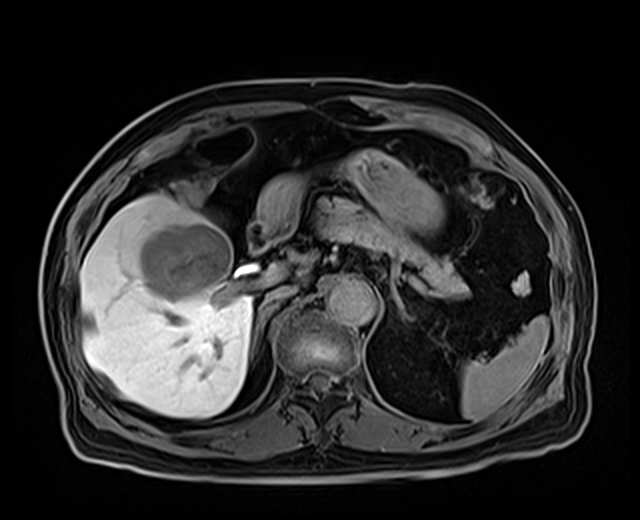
Liver MRI in the hepatobiliary phase after gadoxetic acid, axial image.
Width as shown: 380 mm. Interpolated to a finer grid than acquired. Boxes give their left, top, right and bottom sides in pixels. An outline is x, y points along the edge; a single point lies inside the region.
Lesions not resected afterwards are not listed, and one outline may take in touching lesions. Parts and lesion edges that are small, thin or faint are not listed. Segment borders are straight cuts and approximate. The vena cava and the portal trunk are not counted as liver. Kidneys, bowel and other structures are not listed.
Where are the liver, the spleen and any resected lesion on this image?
The liver is seen at outline (144, 192) (169, 192) (178, 204) (223, 230) (235, 244) (235, 269) (227, 283) (242, 294) (251, 296) (245, 377) (231, 405) (211, 417) (168, 417) (131, 399) (122, 399) (116, 395) (116, 388) (84, 357) (80, 266) (106, 220) (120, 206). The spleen is seen at outline (540, 316) (547, 320) (547, 335) (529, 377) (485, 417) (472, 419) (466, 415) (464, 384) (470, 362) (477, 360) (484, 366) (495, 362) (502, 352) (518, 345) (518, 336). The lesion lies at outline (182, 224) (213, 226) (229, 240) (233, 255) (229, 273) (217, 287) (187, 301) (168, 301) (148, 293) (140, 265) (140, 250) (146, 238) (166, 226), lying in segment V, 57 mm across on this slice, darker than the surrounding parenchyma.